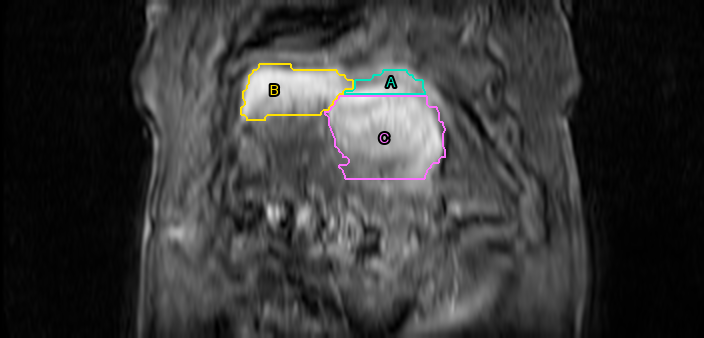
Hepatobiliary-phase MRI of the liver with Gd-EOB-DTPA, coronal reformat, with lettered outlines.
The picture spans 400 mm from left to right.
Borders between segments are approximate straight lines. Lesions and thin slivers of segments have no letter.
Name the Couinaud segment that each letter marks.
A: Couinaud segment II
B: Couinaud segment IV
C: Couinaud segment III